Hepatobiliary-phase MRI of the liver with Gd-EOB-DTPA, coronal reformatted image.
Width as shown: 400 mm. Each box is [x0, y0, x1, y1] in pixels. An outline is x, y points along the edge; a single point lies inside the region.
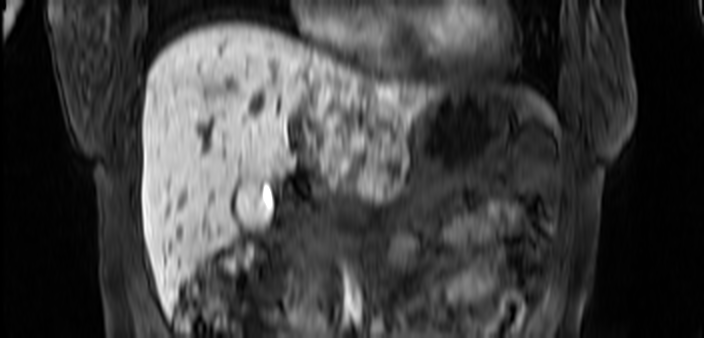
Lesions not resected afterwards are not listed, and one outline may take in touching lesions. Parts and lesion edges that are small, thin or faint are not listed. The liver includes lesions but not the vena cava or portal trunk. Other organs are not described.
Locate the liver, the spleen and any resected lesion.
The liver occupies outline 225,16 268,21 335,63 371,79 438,90 441,98 413,122 405,188 384,205 363,205 352,189 324,194 320,165 308,157 312,149 297,126 289,138 297,154 293,172 239,175 229,202 237,236 195,265 167,321 142,225 146,75 187,26. The spleen is seen at [520, 127, 555, 173]. The focal liver lesion lies at [300, 79, 425, 205], longest diameter 80 mm here.